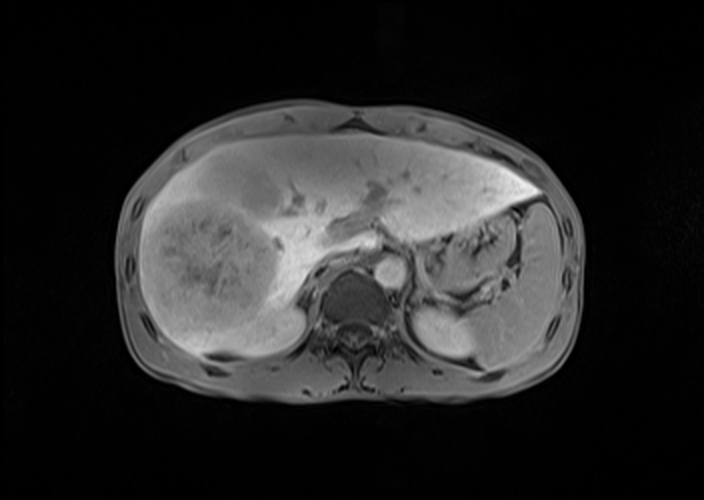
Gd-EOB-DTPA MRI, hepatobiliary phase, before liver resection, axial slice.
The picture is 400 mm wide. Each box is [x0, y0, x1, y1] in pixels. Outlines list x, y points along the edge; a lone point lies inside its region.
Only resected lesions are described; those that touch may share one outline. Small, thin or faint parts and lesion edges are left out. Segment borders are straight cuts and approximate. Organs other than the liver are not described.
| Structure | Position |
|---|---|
| segment I | [334, 230, 383, 253] |
| segment III | [378, 136, 539, 241] |
| segment IV | outline 364,130 374,136 403,137 381,172 377,187 360,197 349,213 336,217 329,229 254,139 258,136 |
| segment VII | outline 170,180 187,186 317,258 285,309 257,335 235,347 207,351 190,351 182,347 160,329 140,289 140,230 154,198 |
| segment VIII | outline 242,138 255,140 329,230 333,244 329,255 321,259 312,257 172,179 212,148 |
| focal liver lesion | [144, 152, 281, 333]; located in segment VII with extension into segment VIII; measuring 108 mm on this slice; darker than the surrounding parenchyma |